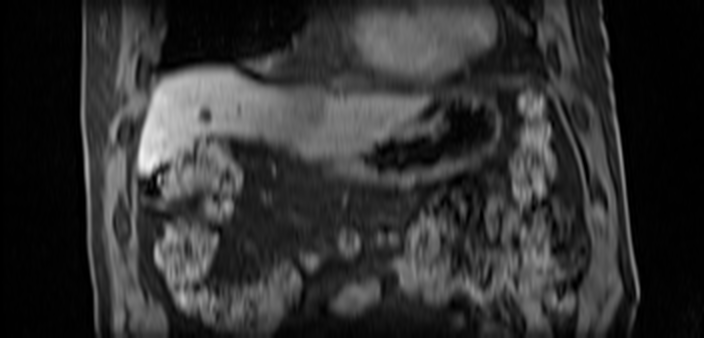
Gd-EOB-DTPA MRI, hepatobiliary phase, before liver resection, coronal reformatted image.
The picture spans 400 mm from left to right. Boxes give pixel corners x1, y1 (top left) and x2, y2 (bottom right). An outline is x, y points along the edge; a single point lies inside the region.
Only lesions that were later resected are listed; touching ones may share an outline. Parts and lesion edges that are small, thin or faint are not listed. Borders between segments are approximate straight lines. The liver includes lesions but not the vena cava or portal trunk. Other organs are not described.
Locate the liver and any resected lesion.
Liver: x1=138 y1=69 x2=425 y2=173. The hepatic lesion occupies x1=290 y1=90 x2=323 y2=126, in segments II and IV, measuring 26 mm on this slice.